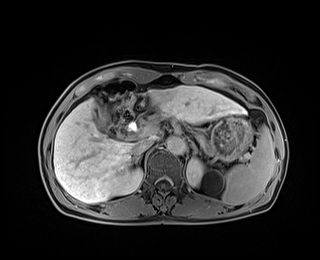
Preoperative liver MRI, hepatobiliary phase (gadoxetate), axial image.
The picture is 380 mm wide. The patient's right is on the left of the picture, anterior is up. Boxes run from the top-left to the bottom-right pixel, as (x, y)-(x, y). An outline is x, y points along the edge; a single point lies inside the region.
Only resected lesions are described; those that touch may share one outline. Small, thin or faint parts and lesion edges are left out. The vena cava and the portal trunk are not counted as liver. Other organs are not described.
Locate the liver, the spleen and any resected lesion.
The liver is seen at (53, 97)-(133, 203) and (145, 85)-(247, 125). The spleen occupies outline (264, 129) (268, 131) (271, 139) (271, 167) (265, 183) (257, 192) (242, 201) (225, 201) (224, 196) (226, 193) (228, 175) (237, 167) (244, 168) (249, 165) (251, 159) (254, 156) (256, 148) (258, 147).
No lesion that was later resected is cut by this slice.